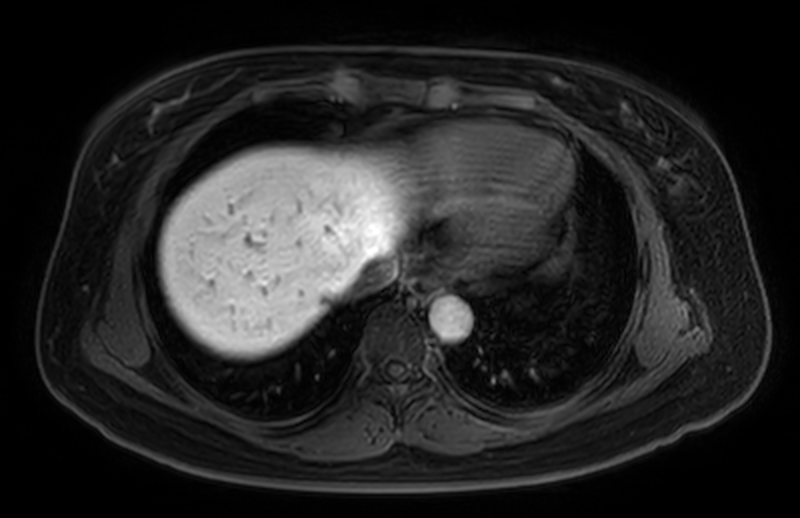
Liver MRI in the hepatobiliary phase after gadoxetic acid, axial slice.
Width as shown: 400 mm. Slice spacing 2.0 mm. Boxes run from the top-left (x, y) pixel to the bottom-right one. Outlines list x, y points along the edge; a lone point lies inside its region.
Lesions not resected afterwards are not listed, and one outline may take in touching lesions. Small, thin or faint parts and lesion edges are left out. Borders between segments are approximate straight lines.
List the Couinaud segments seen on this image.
S2, S4, S7 and S8.
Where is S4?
Outline 264,148 305,148 355,156 377,253 354,269 271,223 194,187 224,164.
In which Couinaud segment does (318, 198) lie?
S4.